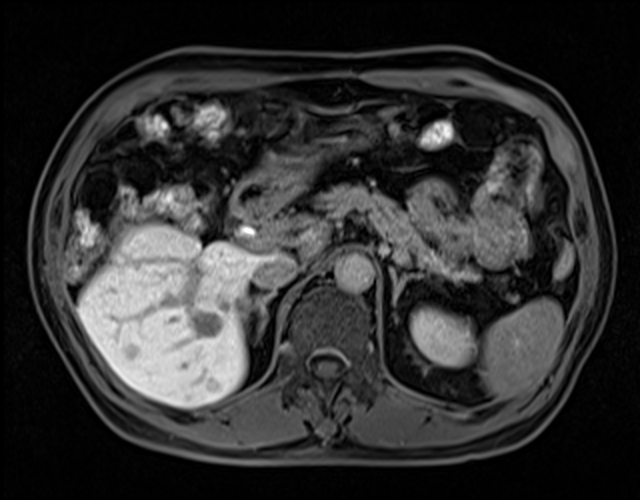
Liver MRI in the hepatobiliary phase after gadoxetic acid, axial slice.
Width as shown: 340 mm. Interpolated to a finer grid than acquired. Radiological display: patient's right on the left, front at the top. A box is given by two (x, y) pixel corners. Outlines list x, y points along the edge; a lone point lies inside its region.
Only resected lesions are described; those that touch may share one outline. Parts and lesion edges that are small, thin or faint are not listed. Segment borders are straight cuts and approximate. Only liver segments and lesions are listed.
{"segment V (right anterior section, inferior)": "outline (142, 224) (187, 228) (197, 232) (202, 244) (216, 240) (229, 242) (255, 256) (257, 265) (245, 273) (84, 281) (108, 257) (126, 230)", "segment VI (right posterior section, inferior)": "outline (246, 272) (253, 272) (245, 292) (249, 313) (241, 316) (247, 373) (237, 389) (219, 401) (195, 409) (176, 409) (156, 403) (128, 385) (94, 345) (78, 311) (78, 290) (84, 282) (170, 276) (195, 278)", "hepatic lesion 1": "outline (132, 342) (136, 346) (139, 346) (139, 355) (133, 361) (130, 361) (126, 357) (126, 348); in segment VI; 10 mm across on this slice; darker than the surrounding parenchyma", "hepatic lesion 2": "outline (166, 292) (173, 294) (177, 298) (177, 303) (173, 307) (162, 307) (158, 303) (158, 300); in segment VI; longest diameter 11 mm here; hypointense to the surrounding liver", "hepatic lesion 3": "outline (194, 310) (217, 312) (223, 320) (221, 333) (217, 337) (198, 339) (194, 335) (194, 330) (188, 325) (190, 314) and outline (222, 300) (225, 300) (229, 304) (229, 309) (225, 313) (222, 313) (218, 309) (218, 304); lying in segment VI; measuring 19 mm on this slice (largest piece); darker than the surrounding parenchyma", "hepatic lesion 4": "outline (236, 296) (247, 296) (249, 298) (249, 313) (247, 315) (240, 315) (236, 311) (236, 308) (234, 307) (234, 298); lying in segment VI; measuring 12 mm on this slice; darker than the surrounding parenchyma"}